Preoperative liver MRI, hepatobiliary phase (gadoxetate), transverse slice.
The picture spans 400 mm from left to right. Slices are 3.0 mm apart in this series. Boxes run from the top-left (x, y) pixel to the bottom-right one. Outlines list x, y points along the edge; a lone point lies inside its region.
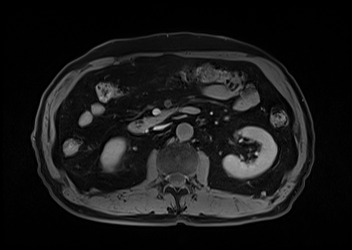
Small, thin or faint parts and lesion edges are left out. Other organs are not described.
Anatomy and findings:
- Right back muscle group (paraspinal): (89, 189) to (174, 211)
- Left back muscle group (paraspinal): (180, 189) to (263, 213)